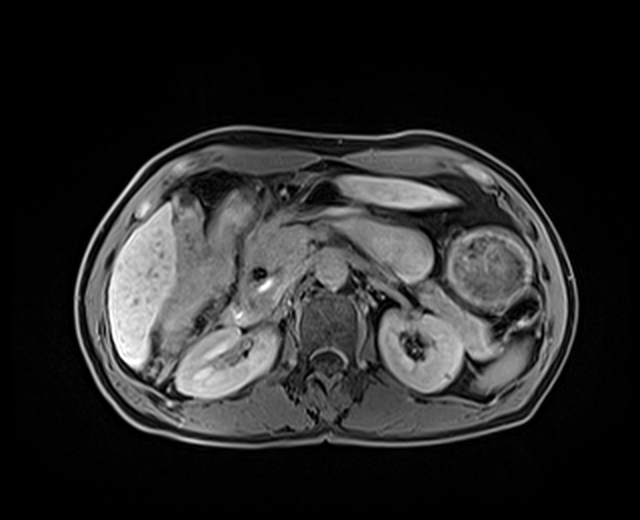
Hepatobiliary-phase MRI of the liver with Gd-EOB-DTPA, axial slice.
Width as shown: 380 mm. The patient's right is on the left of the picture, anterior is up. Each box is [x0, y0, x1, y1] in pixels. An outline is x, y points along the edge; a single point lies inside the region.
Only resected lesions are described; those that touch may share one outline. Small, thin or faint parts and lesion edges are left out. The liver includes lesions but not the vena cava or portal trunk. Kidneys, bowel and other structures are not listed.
{"liver": "[108, 202, 177, 371] and [336, 174, 461, 209]", "spleen": "outline 516,348 525,350 527,354 519,371 498,381 495,385 484,387 482,383 484,376 487,376 488,372 495,370 498,366 501,366 510,357 512,350", "right paraspinal musculature": "[184, 386, 323, 433]", "left paraspinal musculature": "[330, 386, 475, 433]"}
This slice passes through no resected lesion.